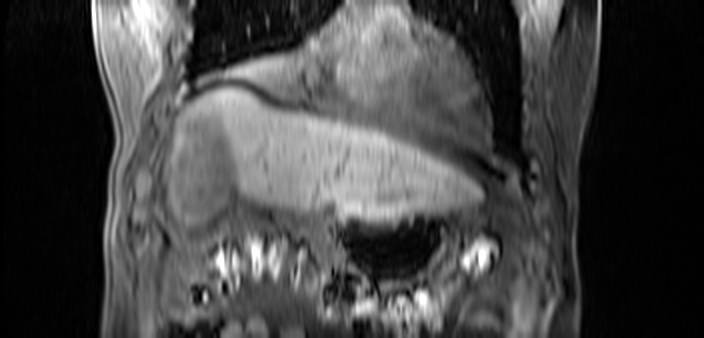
Gadoxetic acid (Gd-EOB-DTPA) enhanced liver MRI, hepatobiliary phase, coronal reformat.
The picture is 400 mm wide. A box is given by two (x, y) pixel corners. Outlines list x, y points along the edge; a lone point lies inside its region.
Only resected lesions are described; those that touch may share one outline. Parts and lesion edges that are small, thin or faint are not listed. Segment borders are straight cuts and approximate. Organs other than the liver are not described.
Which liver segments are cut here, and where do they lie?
Couinaud segment II occupies (346, 127)-(465, 179). Couinaud segment III occupies (334, 179)-(481, 221). Couinaud segment IV: (258, 100)-(357, 210). Couinaud segment V occupies (162, 180)-(257, 226). Couinaud segment VIII: (166, 85)-(257, 179). The focal liver lesion lies at (168, 116)-(245, 221), lying in Couinaud segments V and VIII, 62 mm across on this slice, darker than the surrounding parenchyma.